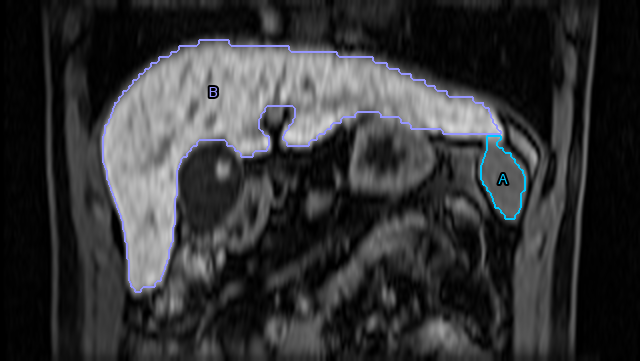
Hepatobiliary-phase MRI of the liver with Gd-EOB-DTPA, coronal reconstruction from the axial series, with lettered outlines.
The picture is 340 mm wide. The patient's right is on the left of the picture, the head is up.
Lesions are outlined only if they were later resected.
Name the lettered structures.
A: spleen
B: liver